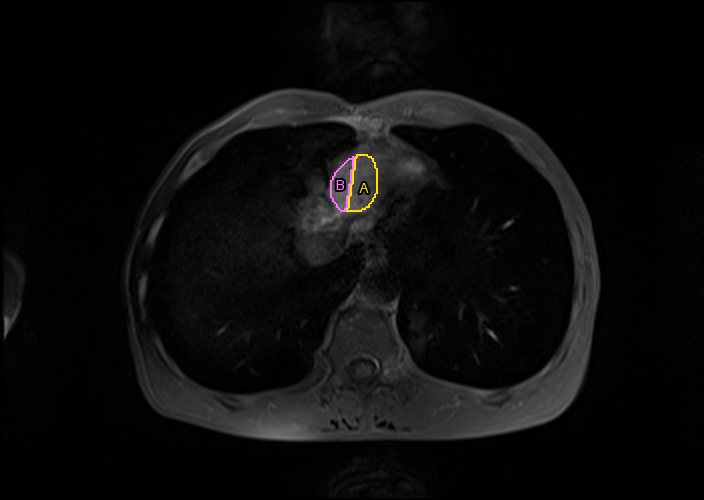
Liver MRI in the hepatobiliary phase after gadoxetic acid, transverse slice, with regions outlined and lettered.
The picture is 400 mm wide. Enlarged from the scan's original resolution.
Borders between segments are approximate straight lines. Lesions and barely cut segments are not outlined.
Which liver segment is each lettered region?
A: segment II (left lateral section, superior)
B: segment IV (left medial section)